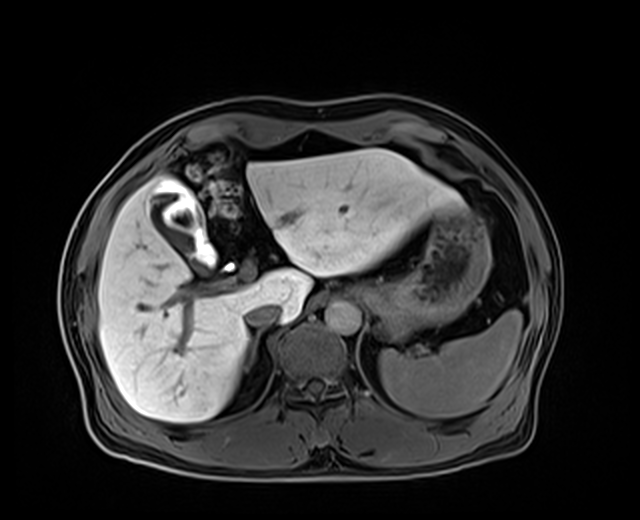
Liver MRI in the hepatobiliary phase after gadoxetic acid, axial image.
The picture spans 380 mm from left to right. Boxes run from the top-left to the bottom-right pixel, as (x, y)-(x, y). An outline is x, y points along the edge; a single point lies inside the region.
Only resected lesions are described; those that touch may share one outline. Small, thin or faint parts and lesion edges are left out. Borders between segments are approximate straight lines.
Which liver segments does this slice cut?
Segments I, III, IV, V and VI.
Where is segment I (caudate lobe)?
Outline (274, 268) (293, 268) (313, 278) (313, 287) (303, 298) (301, 311) (289, 323) (280, 321) (282, 312) (279, 305) (264, 303) (252, 307) (248, 299) (248, 286).
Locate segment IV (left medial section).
Outline (144, 186) (149, 188) (149, 207) (151, 208) (151, 219) (147, 215) (144, 215) (141, 211) (138, 211) (137, 209) (134, 209) (128, 205) (128, 200).
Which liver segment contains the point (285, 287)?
Segment I (caudate lobe).
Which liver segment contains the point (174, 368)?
Segment VI (right posterior section, inferior).